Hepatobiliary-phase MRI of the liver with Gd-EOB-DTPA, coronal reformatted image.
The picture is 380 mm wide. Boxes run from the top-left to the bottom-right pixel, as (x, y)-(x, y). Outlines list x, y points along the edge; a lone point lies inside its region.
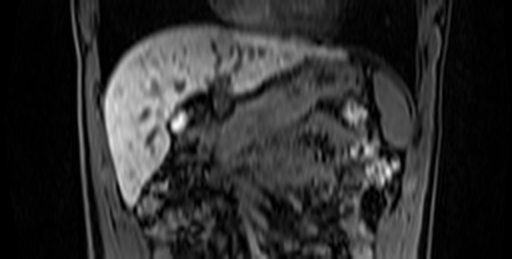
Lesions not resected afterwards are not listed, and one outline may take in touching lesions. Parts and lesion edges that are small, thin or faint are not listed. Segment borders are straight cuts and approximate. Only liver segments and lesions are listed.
{"segment II": "outline (241, 32) (258, 32) (260, 36) (276, 36) (278, 40) (304, 40) (307, 45) (319, 45) (321, 49) (341, 49) (345, 55) (340, 60) (306, 56) (270, 76) (232, 76) (234, 53)", "segment III": "outline (232, 77) (265, 77) (265, 79) (261, 80) (248, 92) (235, 92) (232, 87)", "segment IV": "outline (183, 24) (214, 24) (216, 28) (228, 28) (230, 32) (239, 33) (231, 72) (224, 76) (213, 76) (205, 82) (204, 88) (198, 92) (191, 92) (188, 96) (182, 96) (180, 92)", "segment V": "outline (107, 93) (181, 94) (181, 99) (165, 122) (169, 138) (167, 152) (157, 168) (139, 187) (133, 205) (128, 205) (124, 201) (110, 152) (104, 116)", "segment VIII": "outline (175, 24) (181, 25) (179, 92) (108, 92) (110, 78) (124, 53) (132, 49) (139, 40) (151, 36) (153, 32) (173, 28)"}
No resected lesion lies on this slice.